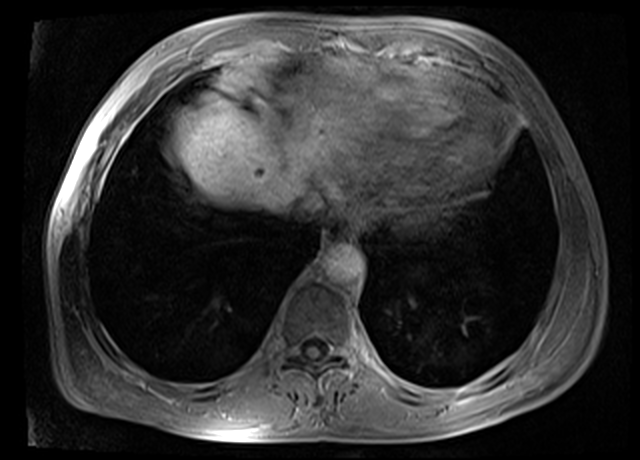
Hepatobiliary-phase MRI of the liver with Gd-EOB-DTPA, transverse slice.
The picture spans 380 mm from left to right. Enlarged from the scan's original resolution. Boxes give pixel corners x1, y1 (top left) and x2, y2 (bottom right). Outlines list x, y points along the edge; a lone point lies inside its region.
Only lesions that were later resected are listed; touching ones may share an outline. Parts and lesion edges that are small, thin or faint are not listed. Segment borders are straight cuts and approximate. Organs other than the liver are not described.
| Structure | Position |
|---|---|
| S4 | outline 224,106 231,106 252,120 269,122 286,134 303,136 313,132 319,138 317,155 303,174 301,187 295,195 288,199 262,171 238,135 |
| S8 | outline 216,108 223,108 261,171 287,198 285,203 277,207 224,203 210,197 190,177 178,153 180,124 |
This slice passes through no resected lesion.